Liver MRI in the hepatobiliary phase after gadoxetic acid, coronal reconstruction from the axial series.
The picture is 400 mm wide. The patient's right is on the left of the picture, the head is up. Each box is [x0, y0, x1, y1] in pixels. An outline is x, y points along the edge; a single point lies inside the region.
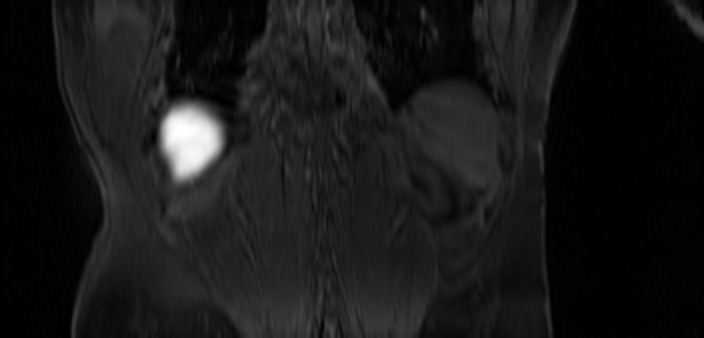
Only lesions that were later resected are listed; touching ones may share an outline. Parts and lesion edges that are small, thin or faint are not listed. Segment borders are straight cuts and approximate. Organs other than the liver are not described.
Segment VI lies at (189, 153). Segment VII: (187, 120).
This slice passes through no resected lesion.